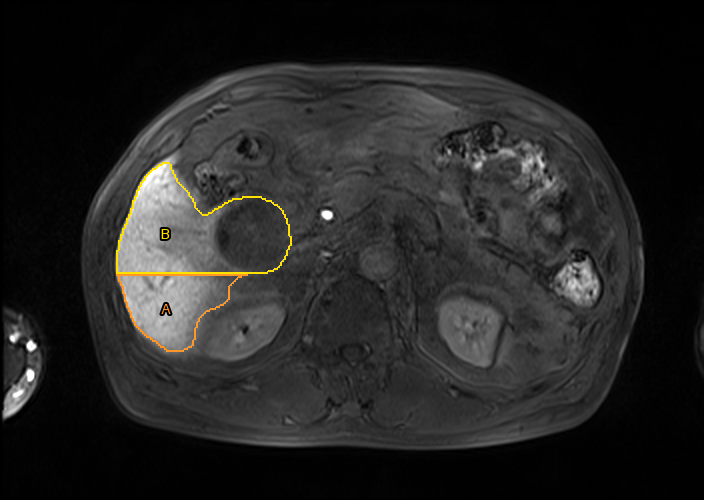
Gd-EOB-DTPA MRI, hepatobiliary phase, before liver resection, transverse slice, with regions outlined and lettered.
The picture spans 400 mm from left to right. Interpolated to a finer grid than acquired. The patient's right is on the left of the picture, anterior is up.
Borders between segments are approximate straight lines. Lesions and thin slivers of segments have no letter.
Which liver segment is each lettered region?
A: segment 6
B: segment 5